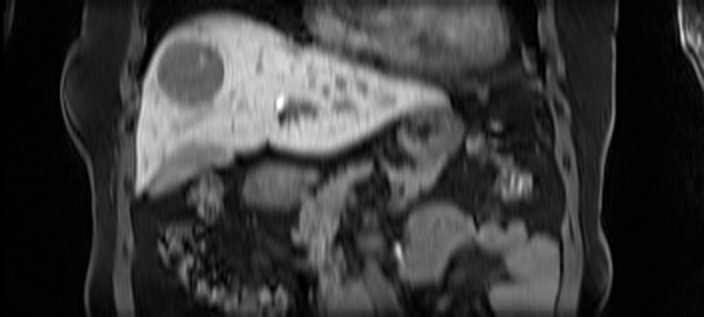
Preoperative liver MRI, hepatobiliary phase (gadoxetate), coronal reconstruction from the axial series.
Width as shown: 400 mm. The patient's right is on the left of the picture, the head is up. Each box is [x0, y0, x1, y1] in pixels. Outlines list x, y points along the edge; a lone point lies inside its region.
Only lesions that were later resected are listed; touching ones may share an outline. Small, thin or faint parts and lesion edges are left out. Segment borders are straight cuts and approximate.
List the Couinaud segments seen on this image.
Segments 2, 3, 4, 5 and 8.
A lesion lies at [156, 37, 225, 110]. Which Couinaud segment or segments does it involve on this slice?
Segment 8.
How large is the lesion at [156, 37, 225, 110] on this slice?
About 47 mm.
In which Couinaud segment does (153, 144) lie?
Segment 5.
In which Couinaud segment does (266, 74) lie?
Segment 4.
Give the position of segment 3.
Outline 305,111 401,111 401,114 391,115 374,131 367,131 356,142 337,147 334,152 291,152 288,147 277,147 276,138 286,122 294,122.
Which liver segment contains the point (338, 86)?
Segment 2.
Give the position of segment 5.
Outline 138,127 221,127 213,133 213,141 219,147 183,147 180,152 173,152 171,157 163,159 143,188 137,189.
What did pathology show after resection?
Hepatocellular carcinoma.